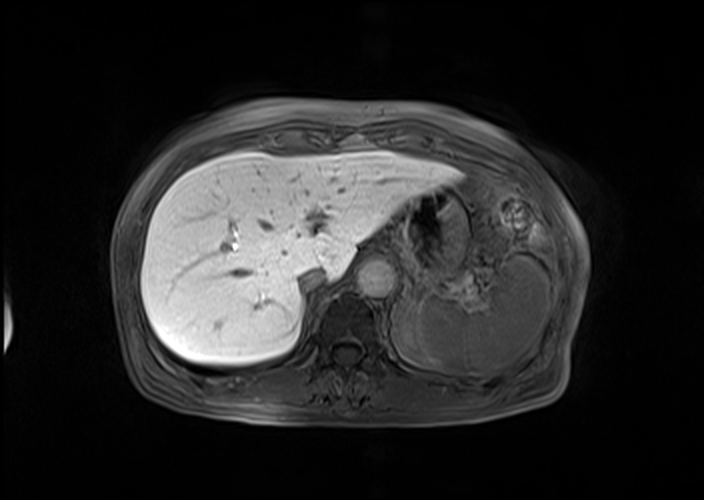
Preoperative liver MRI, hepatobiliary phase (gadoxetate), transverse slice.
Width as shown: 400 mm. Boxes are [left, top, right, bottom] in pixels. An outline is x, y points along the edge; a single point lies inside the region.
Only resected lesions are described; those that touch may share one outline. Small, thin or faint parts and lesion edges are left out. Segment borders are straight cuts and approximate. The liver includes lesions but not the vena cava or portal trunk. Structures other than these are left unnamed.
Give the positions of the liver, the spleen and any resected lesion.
The liver occupies outline 252,152 308,156 391,152 445,164 457,172 457,177 441,189 404,199 357,246 357,255 339,279 328,281 325,269 310,269 299,276 301,333 281,355 249,363 208,363 172,353 154,331 144,305 144,240 152,214 180,176 212,160. Spleen: outline 518,256 541,264 549,280 545,315 527,345 493,369 474,369 438,357 426,343 422,331 426,302 439,300 464,316 487,312 498,290 506,285 512,269 510,264.